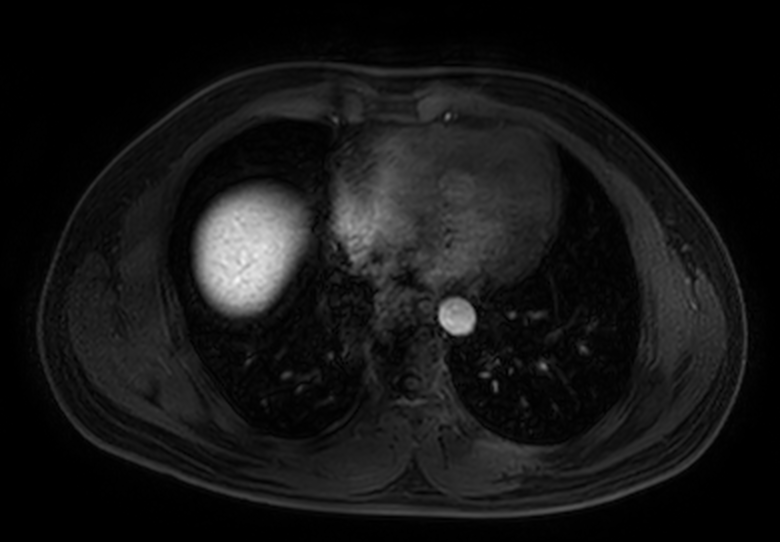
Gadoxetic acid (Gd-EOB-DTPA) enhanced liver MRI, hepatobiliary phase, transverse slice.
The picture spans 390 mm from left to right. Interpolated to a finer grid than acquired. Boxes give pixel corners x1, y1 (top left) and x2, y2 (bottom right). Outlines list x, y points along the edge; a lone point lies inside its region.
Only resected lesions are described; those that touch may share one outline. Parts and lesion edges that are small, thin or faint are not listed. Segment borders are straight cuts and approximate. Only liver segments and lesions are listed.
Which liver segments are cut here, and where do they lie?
Couinaud segment VII is seen at outline 292,266 291,273 271,299 245,309 230,309 220,305 212,297 212,292 204,285. Couinaud segment VIII: x1=196 y1=190 x2=305 y2=283.
No lesion that was later resected is cut by this slice.